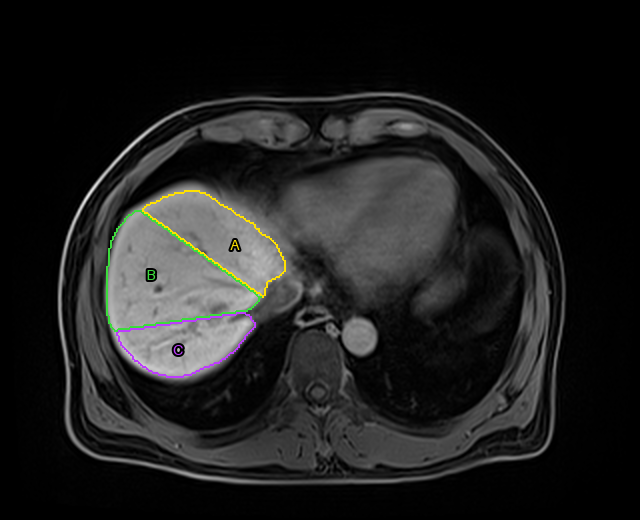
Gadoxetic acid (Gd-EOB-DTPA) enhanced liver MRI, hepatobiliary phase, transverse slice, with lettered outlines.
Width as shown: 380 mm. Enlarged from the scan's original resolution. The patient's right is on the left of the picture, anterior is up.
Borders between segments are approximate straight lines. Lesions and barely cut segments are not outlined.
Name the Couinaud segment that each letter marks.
A: S4
B: S8
C: S7